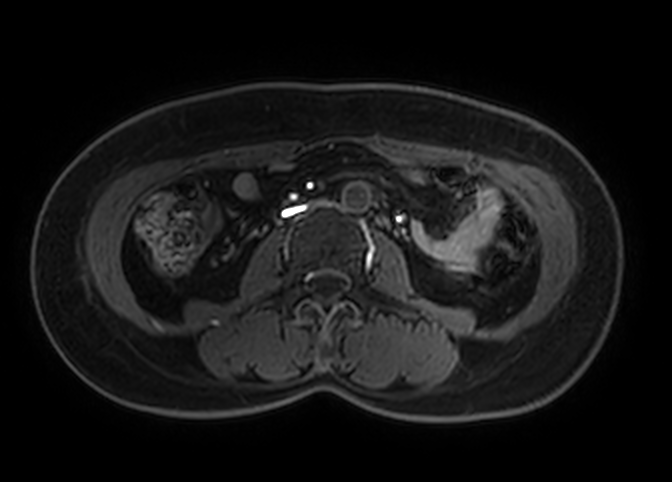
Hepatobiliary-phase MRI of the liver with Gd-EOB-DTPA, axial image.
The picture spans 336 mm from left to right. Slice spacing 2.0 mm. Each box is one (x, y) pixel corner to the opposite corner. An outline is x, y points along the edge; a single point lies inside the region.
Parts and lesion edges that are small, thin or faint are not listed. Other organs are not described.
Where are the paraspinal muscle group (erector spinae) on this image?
The right paraspinal muscle group (erector spinae) lies at (196, 312) to (319, 381). The left paraspinal muscle group (erector spinae) is seen at (336, 316) to (457, 389).